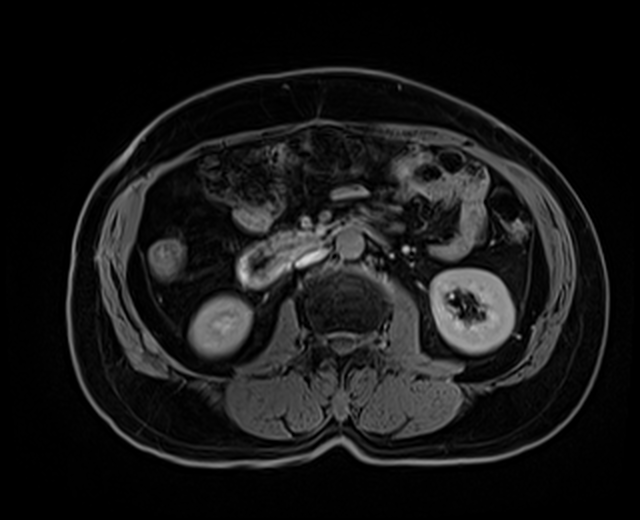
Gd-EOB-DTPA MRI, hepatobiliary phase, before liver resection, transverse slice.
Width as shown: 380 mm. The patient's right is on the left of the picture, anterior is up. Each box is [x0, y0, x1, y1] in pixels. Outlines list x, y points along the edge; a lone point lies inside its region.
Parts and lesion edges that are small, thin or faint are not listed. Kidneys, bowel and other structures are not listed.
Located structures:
- Right paraspinal muscle group: [226, 370, 335, 439]
- Left paraspinal muscle group: [352, 370, 461, 437]